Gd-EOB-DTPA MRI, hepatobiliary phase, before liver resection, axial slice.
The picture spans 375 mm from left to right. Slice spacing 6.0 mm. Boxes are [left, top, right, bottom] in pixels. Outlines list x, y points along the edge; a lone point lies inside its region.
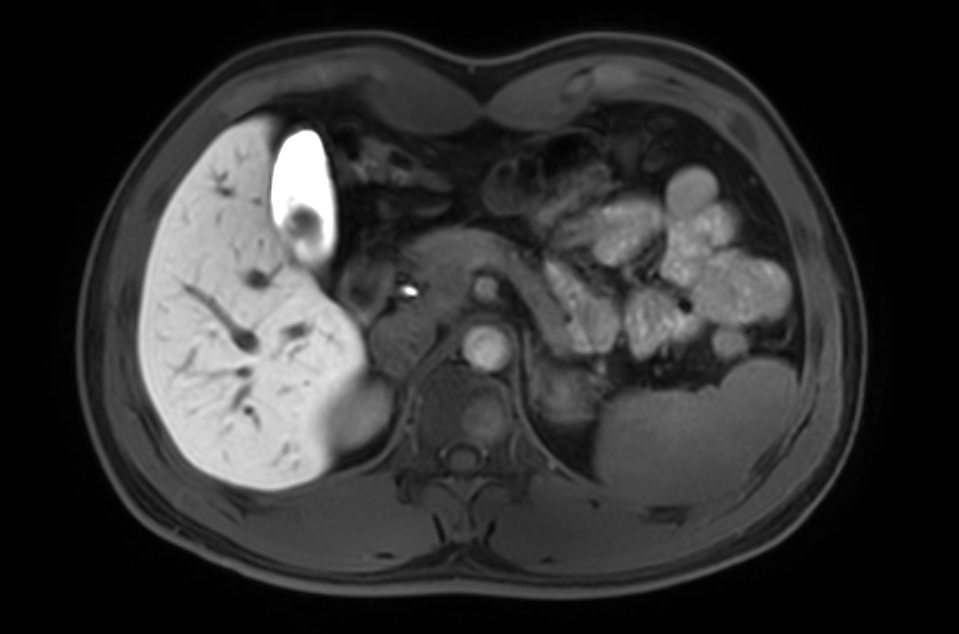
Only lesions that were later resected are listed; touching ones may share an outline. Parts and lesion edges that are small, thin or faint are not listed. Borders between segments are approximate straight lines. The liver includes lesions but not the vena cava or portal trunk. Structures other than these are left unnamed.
The liver lies at [139, 120, 362, 490]. The spleen is seen at [599, 363, 792, 499].
This slice passes through no resected lesion.